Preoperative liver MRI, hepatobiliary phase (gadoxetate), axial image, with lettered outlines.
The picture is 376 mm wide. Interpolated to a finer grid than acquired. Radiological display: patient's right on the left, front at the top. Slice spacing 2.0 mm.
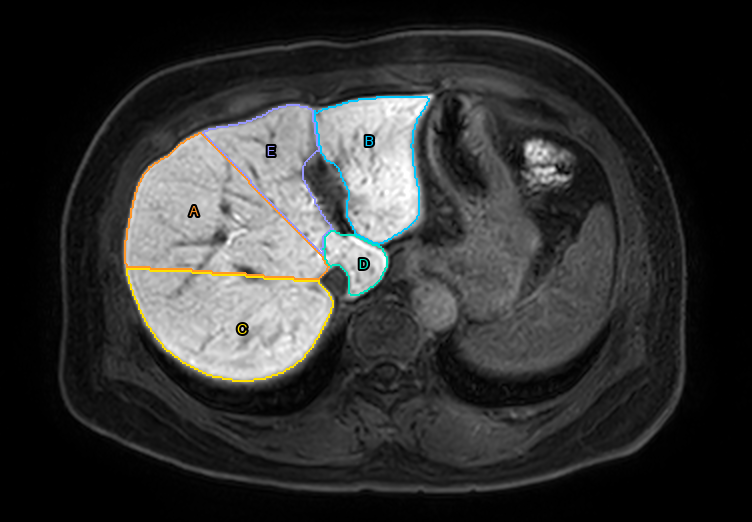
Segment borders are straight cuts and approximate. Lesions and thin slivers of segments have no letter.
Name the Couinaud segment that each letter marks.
A: segment 8
B: segment 3
C: segment 7
D: segment 1
E: segment 4